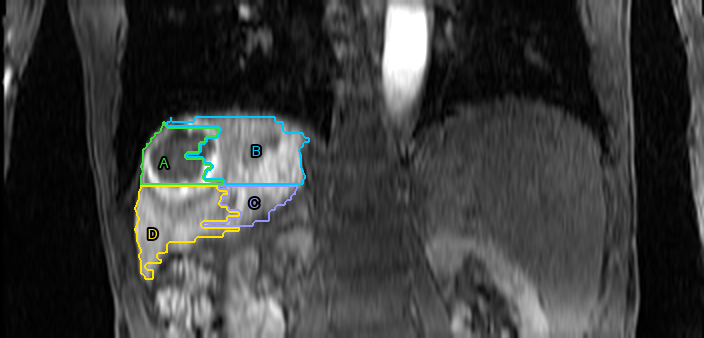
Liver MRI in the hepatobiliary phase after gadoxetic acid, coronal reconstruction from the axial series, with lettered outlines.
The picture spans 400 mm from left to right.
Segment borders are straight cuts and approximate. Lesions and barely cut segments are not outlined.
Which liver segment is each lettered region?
A: segment 8
B: segment 7
C: segment 6
D: segment 5